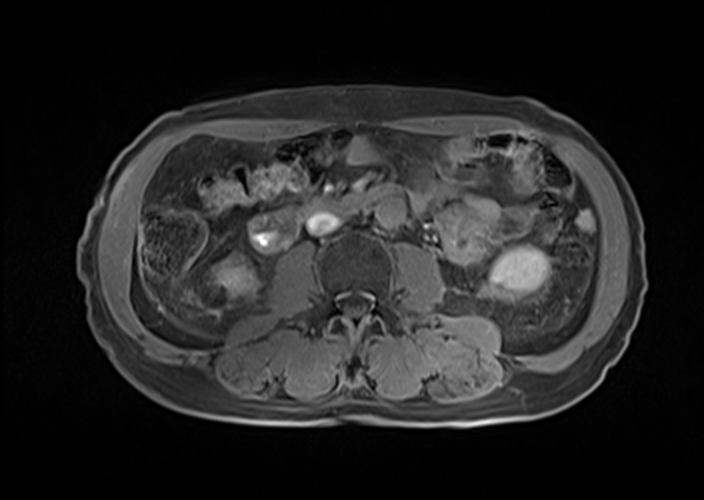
Liver MRI in the hepatobiliary phase after gadoxetic acid, axial image.
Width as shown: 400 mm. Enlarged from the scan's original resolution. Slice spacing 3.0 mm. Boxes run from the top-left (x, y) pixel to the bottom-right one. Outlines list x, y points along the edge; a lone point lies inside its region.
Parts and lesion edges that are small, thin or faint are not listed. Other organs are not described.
The right paraspinal musculature occupies (218, 332) to (343, 399). The left paraspinal musculature is seen at (366, 334) to (499, 401).